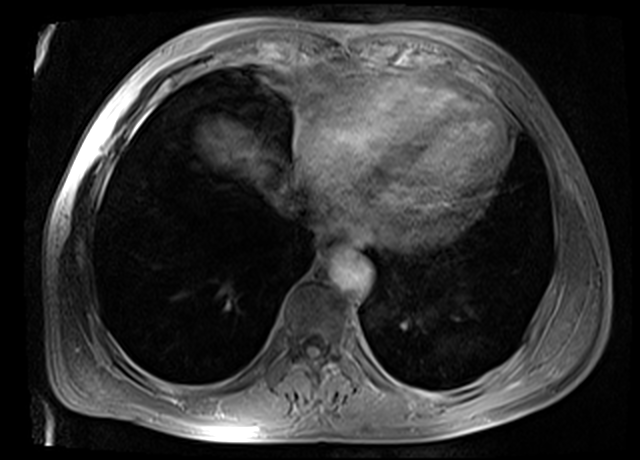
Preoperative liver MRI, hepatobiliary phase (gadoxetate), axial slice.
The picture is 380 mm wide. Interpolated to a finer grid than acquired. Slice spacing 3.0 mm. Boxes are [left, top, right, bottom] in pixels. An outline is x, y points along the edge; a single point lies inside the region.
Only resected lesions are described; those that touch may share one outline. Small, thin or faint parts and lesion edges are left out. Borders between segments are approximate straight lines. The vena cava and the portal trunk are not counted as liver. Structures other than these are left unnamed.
Anatomy and findings:
- Liver: (227, 147)
No resected lesion lies on this slice.